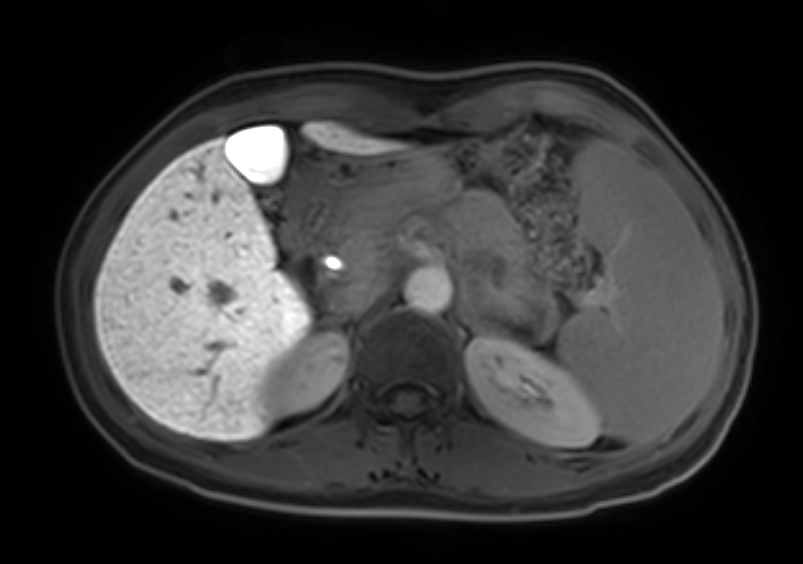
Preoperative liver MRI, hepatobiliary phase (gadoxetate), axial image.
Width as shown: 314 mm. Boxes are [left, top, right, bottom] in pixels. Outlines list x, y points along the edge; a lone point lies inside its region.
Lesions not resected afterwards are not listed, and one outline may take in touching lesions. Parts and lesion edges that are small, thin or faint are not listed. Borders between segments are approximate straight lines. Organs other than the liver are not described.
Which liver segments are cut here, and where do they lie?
Segment III is seen at outline 313,123 331,123 359,136 388,145 385,149 372,153 353,153 332,149 320,144 308,134 307,127. Segment V occupies outline 204,146 244,185 273,247 275,269 301,303 95,305 102,265 134,203 175,160. Segment VI is seen at outline 276,304 301,304 306,322 261,381 261,429 237,439 193,435 148,414 115,377 95,317 95,306.
This slice passes through no resected lesion.